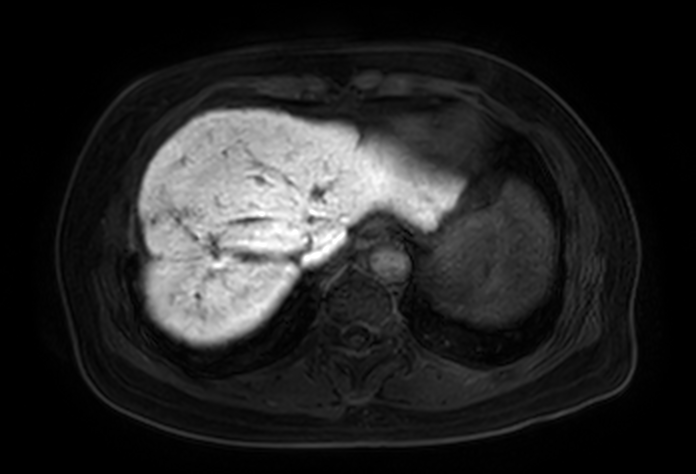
Preoperative liver MRI, hepatobiliary phase (gadoxetate), axial image.
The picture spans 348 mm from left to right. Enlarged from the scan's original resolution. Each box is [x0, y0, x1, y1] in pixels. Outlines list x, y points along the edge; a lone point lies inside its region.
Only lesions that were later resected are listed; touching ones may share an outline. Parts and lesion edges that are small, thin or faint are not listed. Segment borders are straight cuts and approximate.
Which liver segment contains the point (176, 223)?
Segment VIII.
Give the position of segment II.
Outline 312,124 345,126 362,142 389,144 412,164 457,180 459,191 455,201 429,227 385,205 368,209 345,227 325,219 310,221.
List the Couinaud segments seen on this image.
Segments I, II, IV, VII and VIII.
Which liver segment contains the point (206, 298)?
Segment VII.
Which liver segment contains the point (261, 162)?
Segment IV.